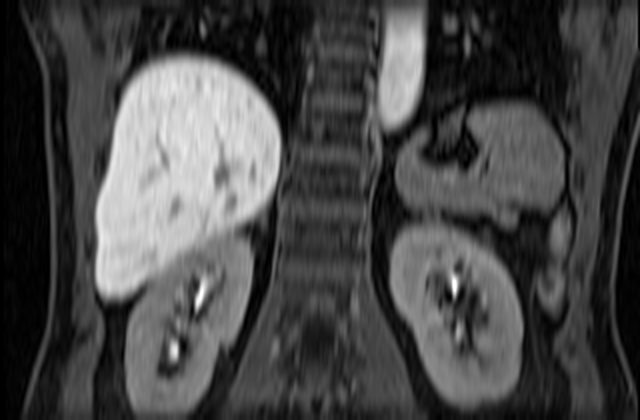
Gadoxetic acid (Gd-EOB-DTPA) enhanced liver MRI, hepatobiliary phase, coronal reformat.
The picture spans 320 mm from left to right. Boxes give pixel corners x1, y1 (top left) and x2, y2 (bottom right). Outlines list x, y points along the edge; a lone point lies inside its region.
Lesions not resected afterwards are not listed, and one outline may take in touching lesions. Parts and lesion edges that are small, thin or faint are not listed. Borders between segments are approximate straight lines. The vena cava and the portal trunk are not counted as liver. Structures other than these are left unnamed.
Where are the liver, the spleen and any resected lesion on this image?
The liver occupies x1=94 y1=56 x2=283 y2=300. Spleen: x1=396 y1=105 x2=563 y2=216.
No resected lesion lies on this slice.